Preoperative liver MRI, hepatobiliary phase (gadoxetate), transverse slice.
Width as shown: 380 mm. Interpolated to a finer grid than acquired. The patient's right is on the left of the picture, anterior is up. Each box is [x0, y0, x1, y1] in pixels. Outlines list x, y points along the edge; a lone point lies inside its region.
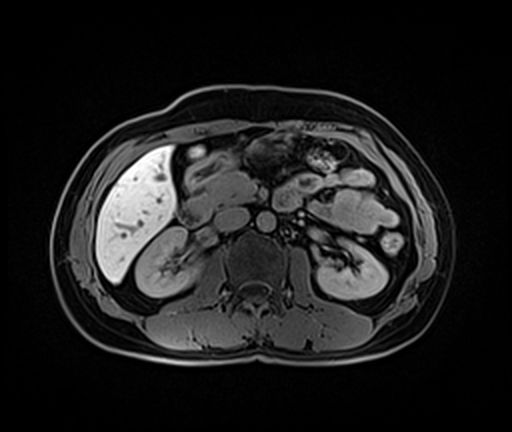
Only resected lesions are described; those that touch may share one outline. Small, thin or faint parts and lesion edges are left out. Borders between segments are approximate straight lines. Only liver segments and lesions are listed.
Segment V lies at (145, 192). Segment VI: (117, 243).
This slice passes through no resected lesion.